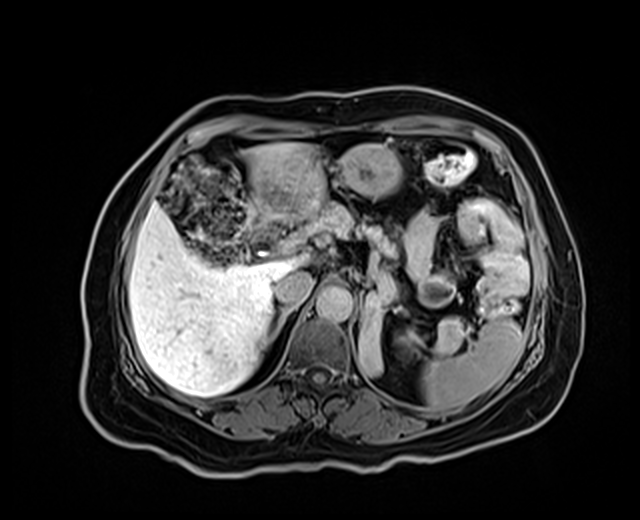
Gadoxetic acid (Gd-EOB-DTPA) enhanced liver MRI, hepatobiliary phase, transverse slice.
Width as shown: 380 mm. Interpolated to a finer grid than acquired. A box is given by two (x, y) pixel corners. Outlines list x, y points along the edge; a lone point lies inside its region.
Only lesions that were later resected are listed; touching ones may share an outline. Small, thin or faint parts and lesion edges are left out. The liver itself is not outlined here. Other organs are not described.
The spleen lies at outline (494, 320) (505, 320) (517, 330) (521, 340) (517, 357) (493, 385) (471, 401) (461, 405) (434, 405) (422, 381) (428, 368) (471, 352) (482, 341) (482, 328). The lesion is seen at outline (276, 148) (307, 150) (325, 172) (323, 201) (303, 215) (272, 217) (256, 201) (256, 190) (252, 185) (254, 164) (266, 152) (273, 152), longest diameter 47 mm here.